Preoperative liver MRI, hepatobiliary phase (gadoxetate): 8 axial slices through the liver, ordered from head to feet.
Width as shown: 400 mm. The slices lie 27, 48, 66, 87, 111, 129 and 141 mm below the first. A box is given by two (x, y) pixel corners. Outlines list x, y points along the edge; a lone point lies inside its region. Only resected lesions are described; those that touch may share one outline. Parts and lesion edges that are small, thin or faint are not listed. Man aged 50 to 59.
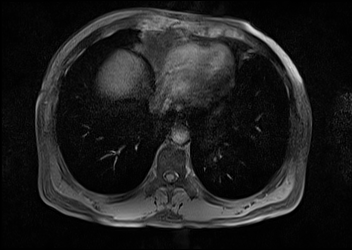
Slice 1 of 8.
Cuts the liver.
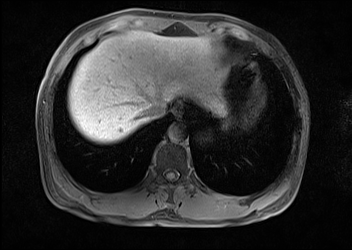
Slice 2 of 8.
Cuts the liver.
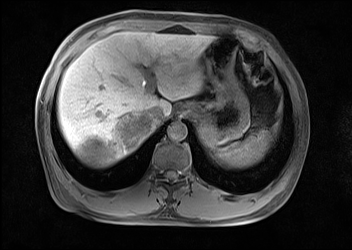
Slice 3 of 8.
Cuts the liver. Hepatic lesion at outline (138, 113) (150, 114) (153, 118) (154, 127) (136, 145) (131, 153) (124, 157) (109, 159) (102, 165) (92, 165) (80, 159) (76, 150) (81, 142) (95, 135) (107, 144) (113, 136) (112, 132) (116, 126) (116, 121) (129, 114), measuring 96 mm on this slice, darker than the surrounding parenchyma.
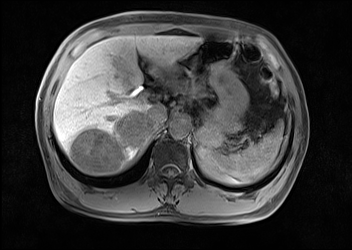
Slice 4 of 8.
Cuts the liver. Hepatic lesion at (70, 111)-(156, 173), measuring 105 mm on this slice, darker than the surrounding parenchyma.
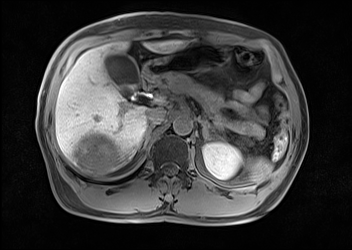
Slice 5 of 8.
Cuts the liver. Hepatic lesion at (71, 131)-(121, 172), 59 mm across on this slice, darker than the surrounding parenchyma.
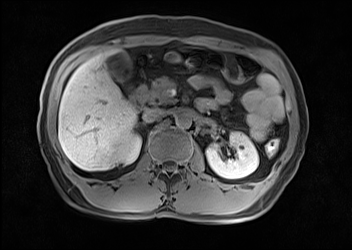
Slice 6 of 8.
Cuts the liver.
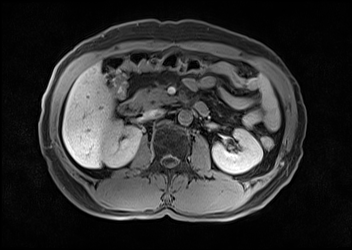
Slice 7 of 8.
Cuts the liver.
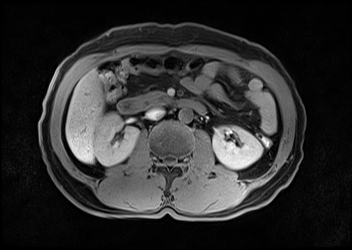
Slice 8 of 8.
Cuts the liver.
Impression: hepatic lesion, up to 107 mm across; later resected. Histology of the resected specimen: hepatocellular carcinoma.